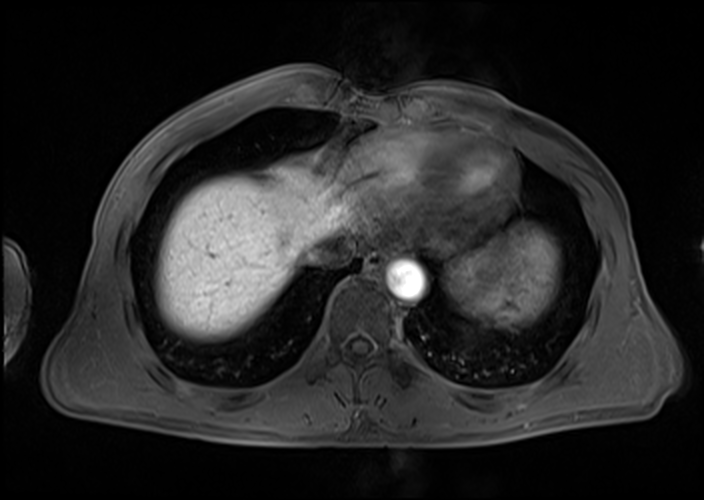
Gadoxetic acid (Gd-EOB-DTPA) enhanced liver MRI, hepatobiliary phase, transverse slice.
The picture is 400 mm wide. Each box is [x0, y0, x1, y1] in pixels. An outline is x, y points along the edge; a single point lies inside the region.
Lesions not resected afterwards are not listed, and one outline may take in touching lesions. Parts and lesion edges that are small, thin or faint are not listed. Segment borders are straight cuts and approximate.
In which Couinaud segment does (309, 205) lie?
Segment IV.
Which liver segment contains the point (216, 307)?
Segment VII.
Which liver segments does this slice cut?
Segments IV, VII and VIII.